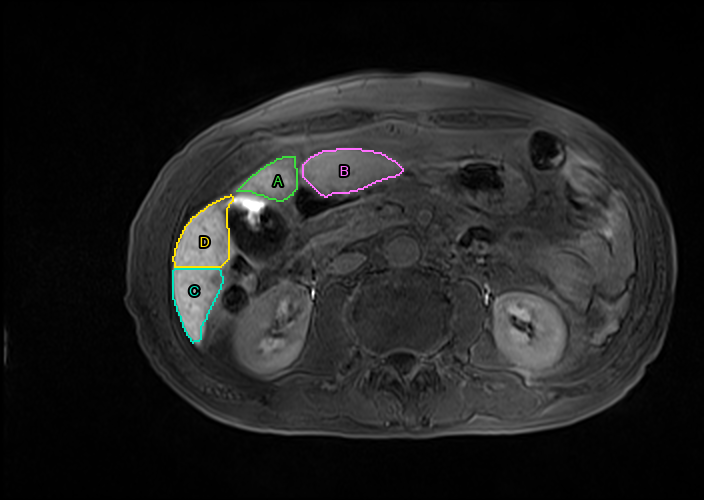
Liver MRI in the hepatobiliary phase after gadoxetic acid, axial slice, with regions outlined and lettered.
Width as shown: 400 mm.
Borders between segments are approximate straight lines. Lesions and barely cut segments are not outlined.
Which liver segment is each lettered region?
A: segment 4
B: segment 3
C: segment 6
D: segment 5